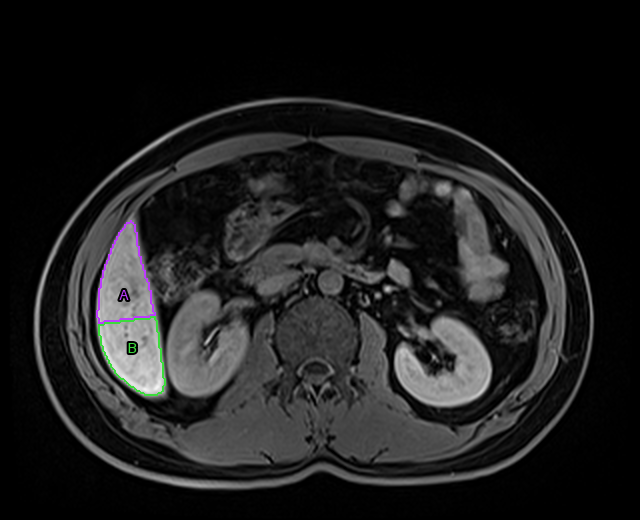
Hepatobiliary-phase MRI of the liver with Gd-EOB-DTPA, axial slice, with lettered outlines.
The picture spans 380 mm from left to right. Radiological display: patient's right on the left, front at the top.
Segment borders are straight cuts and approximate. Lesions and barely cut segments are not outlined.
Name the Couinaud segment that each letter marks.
A: segment V (right anterior section, inferior)
B: segment VI (right posterior section, inferior)